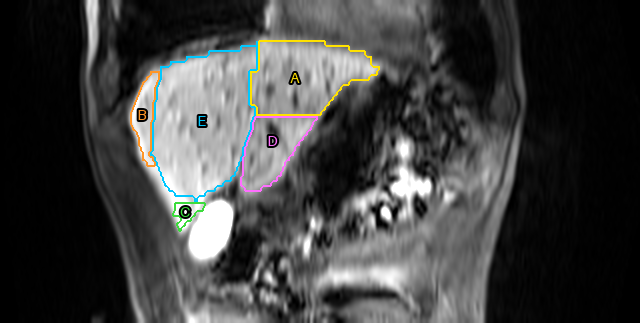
Liver MRI in the hepatobiliary phase after gadoxetic acid, coronal reformatted image, with regions outlined and lettered.
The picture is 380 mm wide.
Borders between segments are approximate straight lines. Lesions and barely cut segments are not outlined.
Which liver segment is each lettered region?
A: S2
B: S8
C: S5
D: S3
E: S4